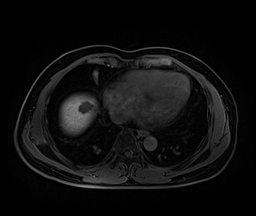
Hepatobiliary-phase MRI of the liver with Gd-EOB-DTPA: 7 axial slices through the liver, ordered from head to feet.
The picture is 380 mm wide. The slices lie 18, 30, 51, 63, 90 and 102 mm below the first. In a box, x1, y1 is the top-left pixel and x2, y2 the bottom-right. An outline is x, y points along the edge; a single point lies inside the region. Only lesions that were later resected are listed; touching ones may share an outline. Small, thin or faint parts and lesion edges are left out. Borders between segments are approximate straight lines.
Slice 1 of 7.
Seen here: Couinaud segments IV, VII and VIII. Lesion 2 at x1=78 y1=102 x2=93 y2=113, in Couinaud segment VIII, extending into Couinaud segment IV, longest diameter 25 mm here, hypointense relative to the liver.
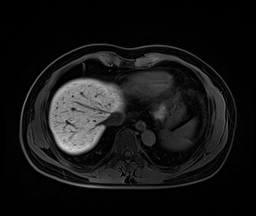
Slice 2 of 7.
Seen here: Couinaud segments II, IV, VII and VIII.
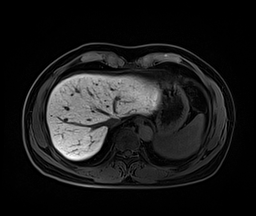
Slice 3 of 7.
Seen here: Couinaud segments II, IV, VII and VIII.
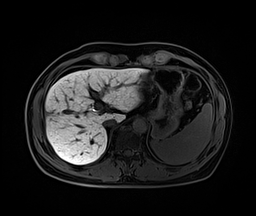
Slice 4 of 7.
Seen here: Couinaud segments I, III, IV, VII and VIII.
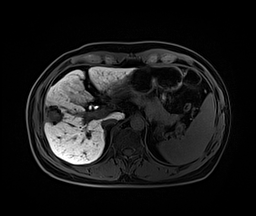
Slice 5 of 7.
Seen here: Couinaud segments I, III, IV, V and VI. Lesion 1 at x1=43 y1=105 x2=63 y2=126, located in Couinaud segment V, longest diameter 34 mm here, hypointense relative to the liver.
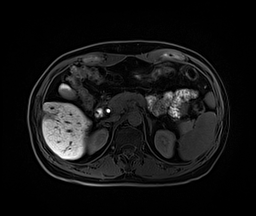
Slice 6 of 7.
Seen here: Couinaud segments V and VI. Lesion 1 at x1=46 y1=113 x2=55 y2=118, located in Couinaud segment V, longest diameter 15 mm here, hypointense relative to the liver.
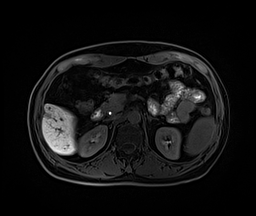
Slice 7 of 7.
Seen here: Couinaud segments V and VI. Lesion 1 at x1=44 y1=113 x2=49 y2=118, located in Couinaud segment V, 10 mm across on this slice, hypointense relative to the liver.
Overall: lesion 1 in Couinaud segment V, up to 38 mm across; lesion 2 in Couinaud segment VIII, partly also Couinaud segment IV, up to 25 mm across; later resected.